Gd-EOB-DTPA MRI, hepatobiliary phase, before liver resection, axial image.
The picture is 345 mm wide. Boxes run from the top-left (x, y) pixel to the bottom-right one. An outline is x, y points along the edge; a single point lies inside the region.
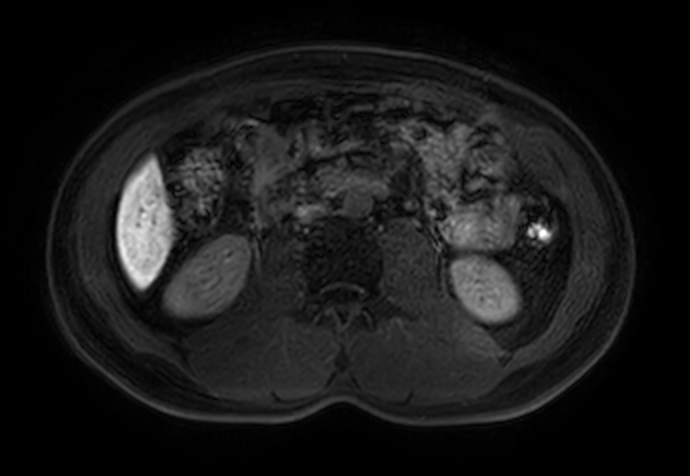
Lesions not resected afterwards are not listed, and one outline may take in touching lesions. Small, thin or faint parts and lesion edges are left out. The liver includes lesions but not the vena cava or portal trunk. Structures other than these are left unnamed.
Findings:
- Liver: outline 152,160 161,176 167,206 169,245 155,277 140,287 130,277 120,255 118,214 126,186
- Right paraspinal musculature: outline 272,326 279,326 280,332 284,326 308,334 331,332 339,353 317,389 297,397 280,397 270,389 265,399 248,401 216,393 192,373 188,365 192,350 233,344
- Left paraspinal musculature: outline 414,328 427,330 450,350 495,358 499,369 493,381 447,401 414,399 413,391 405,399 370,395 352,369 350,344 360,336 383,340 390,330 407,338
This slice passes through no resected lesion.